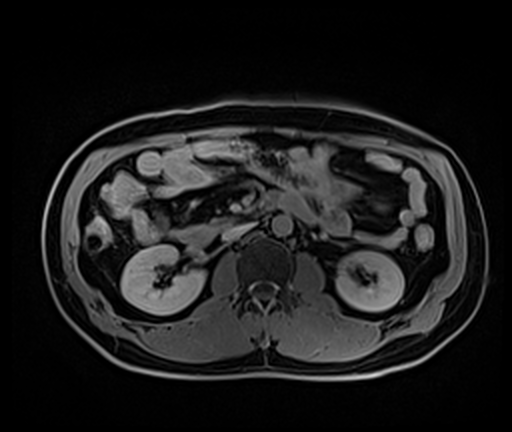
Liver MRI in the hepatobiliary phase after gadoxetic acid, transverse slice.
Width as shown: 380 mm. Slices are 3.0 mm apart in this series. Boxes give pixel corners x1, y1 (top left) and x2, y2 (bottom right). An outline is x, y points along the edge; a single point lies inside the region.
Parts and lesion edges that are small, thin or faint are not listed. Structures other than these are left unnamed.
{"right back muscle group (paraspinal)": "x1=148 y1=312 x2=261 y2=361", "left back muscle group (paraspinal)": "x1=268 y1=310 x2=379 y2=361"}